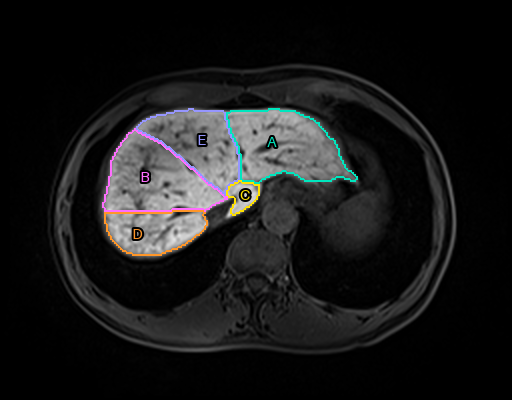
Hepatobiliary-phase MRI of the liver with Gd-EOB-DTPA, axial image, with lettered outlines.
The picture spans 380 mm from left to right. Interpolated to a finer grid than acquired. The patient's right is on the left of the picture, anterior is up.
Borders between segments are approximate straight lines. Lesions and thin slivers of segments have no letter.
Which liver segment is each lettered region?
A: Couinaud segment II
B: Couinaud segment VIII
C: Couinaud segment I
D: Couinaud segment VII
E: Couinaud segment IV